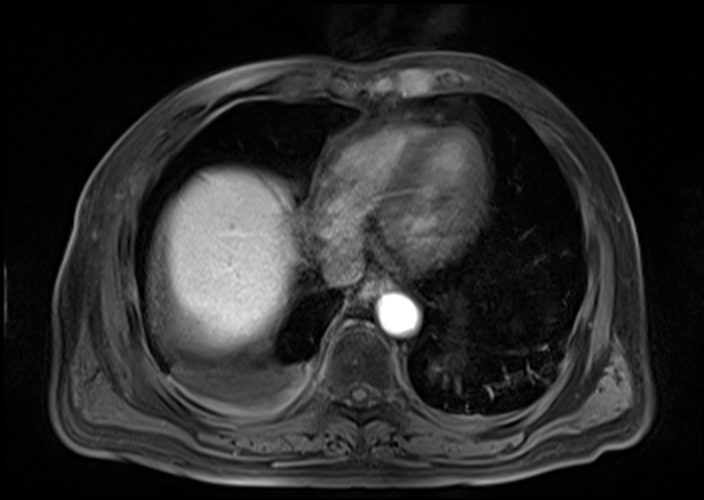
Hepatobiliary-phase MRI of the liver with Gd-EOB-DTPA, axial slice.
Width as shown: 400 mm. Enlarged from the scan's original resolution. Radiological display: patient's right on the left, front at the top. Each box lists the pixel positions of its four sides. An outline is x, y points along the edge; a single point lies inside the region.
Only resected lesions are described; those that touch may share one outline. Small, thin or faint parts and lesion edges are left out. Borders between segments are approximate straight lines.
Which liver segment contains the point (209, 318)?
Segment 7.
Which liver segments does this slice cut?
Segments 4, 7 and 8.